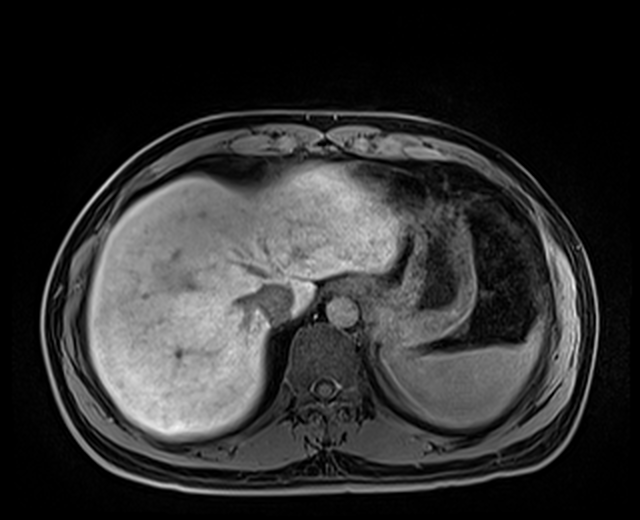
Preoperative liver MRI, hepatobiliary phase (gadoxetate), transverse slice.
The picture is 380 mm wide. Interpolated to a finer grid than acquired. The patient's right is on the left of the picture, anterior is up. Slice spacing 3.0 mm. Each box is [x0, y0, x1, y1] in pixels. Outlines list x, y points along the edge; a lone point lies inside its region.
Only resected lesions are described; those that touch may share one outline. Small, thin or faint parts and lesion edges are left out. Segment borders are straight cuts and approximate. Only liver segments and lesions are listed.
Findings:
- Segment 1: outline 284,278 303,278 304,280 311,280 315,286 315,291 313,292 311,301 299,313 292,313 292,304 294,303 294,298 292,297 290,288 287,285 280,283
- Segment 2: outline 306,166 343,168 356,182 375,190 381,201 401,218 401,235 397,238 395,255 385,269 340,271 313,281 290,277 290,250 276,182
- Segment 4: outline 190,176 211,178 224,186 246,190 257,190 270,184 277,186 289,250 289,277 270,281 138,205 152,192
- Segment 7: outline 250,304 255,304 265,314 267,322 261,350 261,387 251,407 241,417 219,429 203,433 160,433 140,425 120,409 96,369 90,336 203,316
- Segment 8: outline 136,204 269,280 253,292 255,303 90,335 90,296 104,246 122,216
- Hepatic lesion: outline 188,268 193,268 197,272 197,277 195,279 203,286 203,289 199,293 196,293 195,291 186,293 183,289 180,289 176,285 176,278; lying in segment 8; longest diameter 18 mm here; darker than the surrounding parenchyma